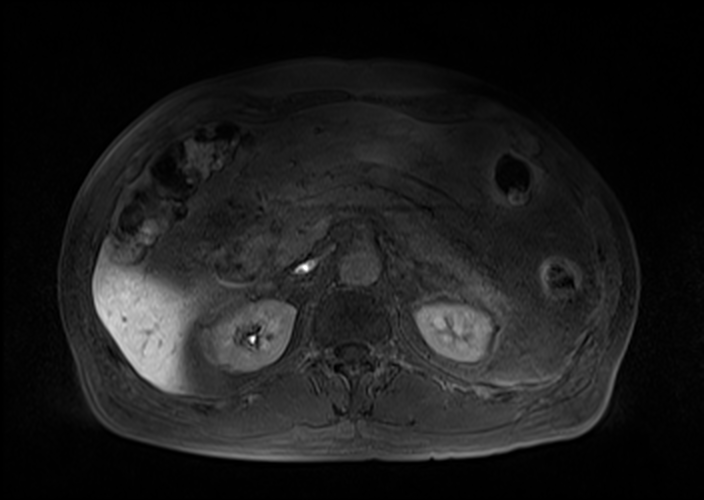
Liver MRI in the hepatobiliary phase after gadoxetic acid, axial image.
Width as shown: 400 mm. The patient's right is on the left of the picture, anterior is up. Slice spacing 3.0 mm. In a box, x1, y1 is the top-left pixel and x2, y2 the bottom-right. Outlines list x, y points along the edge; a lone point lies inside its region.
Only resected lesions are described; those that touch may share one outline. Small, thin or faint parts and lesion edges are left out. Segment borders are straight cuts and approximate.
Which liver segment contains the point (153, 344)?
Couinaud segment VI.
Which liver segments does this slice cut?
Couinaud segments V and VI.
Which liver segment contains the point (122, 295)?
Couinaud segment V.